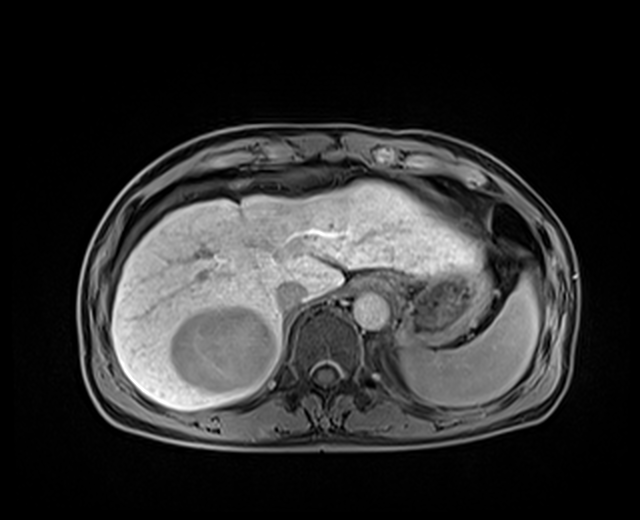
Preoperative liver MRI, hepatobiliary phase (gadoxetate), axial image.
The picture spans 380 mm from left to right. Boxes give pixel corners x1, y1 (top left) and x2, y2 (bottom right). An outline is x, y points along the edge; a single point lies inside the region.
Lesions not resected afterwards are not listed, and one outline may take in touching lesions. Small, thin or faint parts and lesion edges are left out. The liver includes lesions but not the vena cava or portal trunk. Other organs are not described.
Liver: outline 358,180 383,180 405,192 471,238 483,250 483,263 425,277 393,267 338,269 343,285 319,297 310,297 295,279 278,285 273,293 281,314 279,359 265,381 239,399 180,411 132,383 112,343 112,314 122,264 154,222 182,206 218,198 238,204 244,196 305,200. The spleen is seen at outline 522,282 531,288 533,305 537,308 537,331 523,365 507,385 493,395 471,403 436,403 414,389 400,365 402,348 457,352 458,348 475,344 498,323 510,296 516,293 518,284. Focal liver lesion: x1=170 y1=304 x2=277 y2=395, measuring 65 mm on this slice, hypointense relative to the liver.